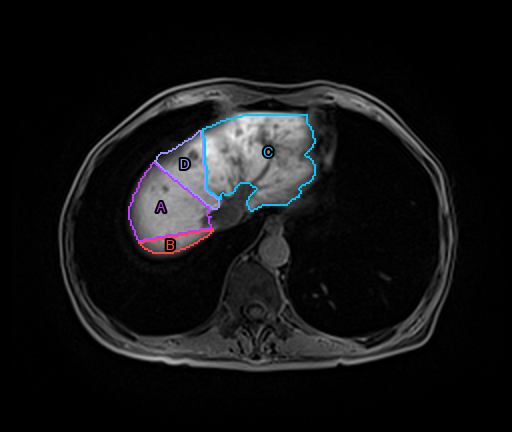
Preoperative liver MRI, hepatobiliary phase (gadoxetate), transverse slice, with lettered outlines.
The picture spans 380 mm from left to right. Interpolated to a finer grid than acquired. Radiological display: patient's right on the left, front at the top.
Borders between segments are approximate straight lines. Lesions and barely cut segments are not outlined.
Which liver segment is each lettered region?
A: segment VIII
B: segment VII
C: segment II
D: segment IV